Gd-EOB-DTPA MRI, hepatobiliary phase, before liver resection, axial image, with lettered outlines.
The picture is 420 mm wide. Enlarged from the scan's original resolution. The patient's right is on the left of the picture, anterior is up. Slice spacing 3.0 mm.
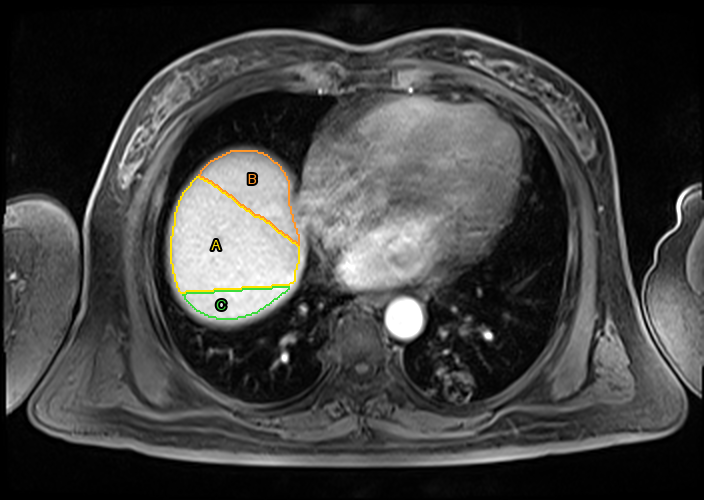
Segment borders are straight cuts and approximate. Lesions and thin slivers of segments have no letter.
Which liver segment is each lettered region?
A: Couinaud segment VIII
B: Couinaud segment IV
C: Couinaud segment VII